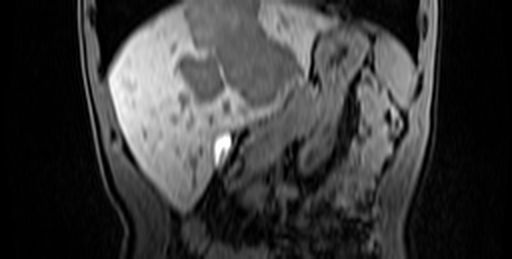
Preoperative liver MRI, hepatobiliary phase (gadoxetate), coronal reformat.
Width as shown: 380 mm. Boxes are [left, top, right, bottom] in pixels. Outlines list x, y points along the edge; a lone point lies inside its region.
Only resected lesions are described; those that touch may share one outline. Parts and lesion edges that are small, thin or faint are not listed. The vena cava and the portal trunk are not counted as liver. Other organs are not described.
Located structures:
- Liver: outline 182,0 287,0 289,4 310,8 318,16 333,21 329,27 315,33 305,75 287,86 271,112 235,124 233,128 211,130 211,172 199,197 187,209 178,209 138,164 118,120 110,87 112,65 132,33 159,16 165,8 172,8
- Spleen: outline 377,40 396,40 411,57 413,79 409,82 407,90 407,104 396,104 384,83 384,78 376,71 374,49
- Liver lesion: outline 196,0 259,0 257,19 293,49 301,65 275,104 248,108 228,84 211,104 196,104 178,71 182,57 204,61 210,55 209,48 194,47 184,19 184,9; 97 mm across on this slice; hypointense to the surrounding liver